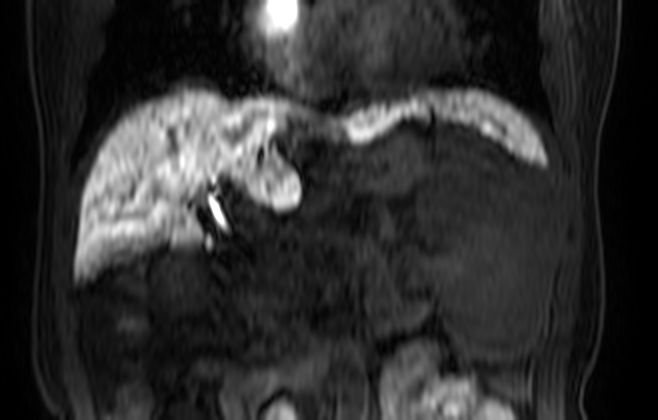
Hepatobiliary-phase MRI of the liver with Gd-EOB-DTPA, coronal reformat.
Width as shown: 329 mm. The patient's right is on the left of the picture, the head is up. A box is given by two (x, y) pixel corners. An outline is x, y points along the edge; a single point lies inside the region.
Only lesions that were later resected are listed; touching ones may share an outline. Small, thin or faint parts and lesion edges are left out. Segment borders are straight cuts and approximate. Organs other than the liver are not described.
{"segment I": "outline (263, 148) (277, 148) (275, 154) (282, 156) (301, 177) (301, 202) (296, 207) (267, 207) (256, 202) (246, 183) (228, 182) (233, 172) (238, 172)", "segment II": "outline (451, 88) (510, 100) (533, 121) (545, 166) (525, 167) (516, 151) (479, 135) (462, 115) (405, 115) (374, 143) (282, 130) (340, 132) (327, 112)", "segment IV": "outline (237, 96) (289, 98) (285, 115) (279, 117) (287, 120) (281, 129) (287, 135) (275, 141) (277, 147) (263, 147) (258, 155) (253, 155) (238, 171) (234, 171) (232, 100)", "segment V": "outline (85, 184) (193, 184) (201, 190) (165, 195) (164, 187) (155, 187) (143, 195) (182, 200) (177, 226) (161, 227) (167, 234) (141, 243) (142, 251) (105, 255) (88, 283) (75, 283) (72, 261) (80, 201) (88, 198)", "segment VIII": "(86, 84)-(233, 183)"}
No resected lesion lies on this slice.